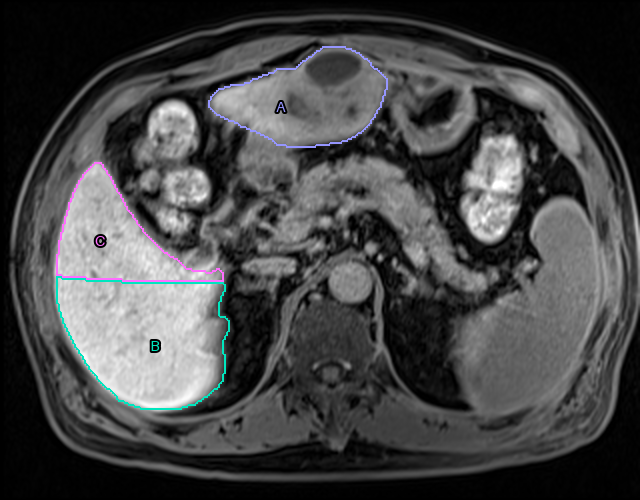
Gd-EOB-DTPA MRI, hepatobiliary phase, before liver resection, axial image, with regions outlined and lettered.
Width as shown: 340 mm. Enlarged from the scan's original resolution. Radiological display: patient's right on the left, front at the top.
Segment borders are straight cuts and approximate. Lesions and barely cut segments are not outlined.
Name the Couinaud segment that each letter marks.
A: segment III (left lateral section, inferior)
B: segment VI (right posterior section, inferior)
C: segment V (right anterior section, inferior)